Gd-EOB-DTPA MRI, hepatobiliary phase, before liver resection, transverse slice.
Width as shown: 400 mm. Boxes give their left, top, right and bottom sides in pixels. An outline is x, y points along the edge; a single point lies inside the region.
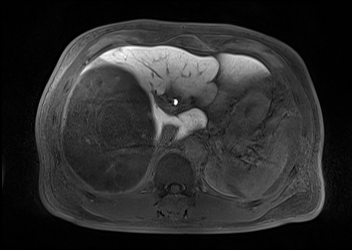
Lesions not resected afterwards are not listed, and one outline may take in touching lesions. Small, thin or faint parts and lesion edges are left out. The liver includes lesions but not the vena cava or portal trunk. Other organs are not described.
Liver: left=60, top=46, right=269, bottom=194. The spleen is seen at outline (280, 138) (284, 138) (288, 143) (285, 162) (280, 173) (262, 193) (257, 196) (246, 196) (233, 184) (233, 175) (247, 173) (253, 167) (259, 166) (261, 163) (267, 161) (274, 145) (280, 140). The liver lesion occupies left=60, top=63, right=158, bottom=194, measuring 151 mm on this slice, darker than the surrounding parenchyma.